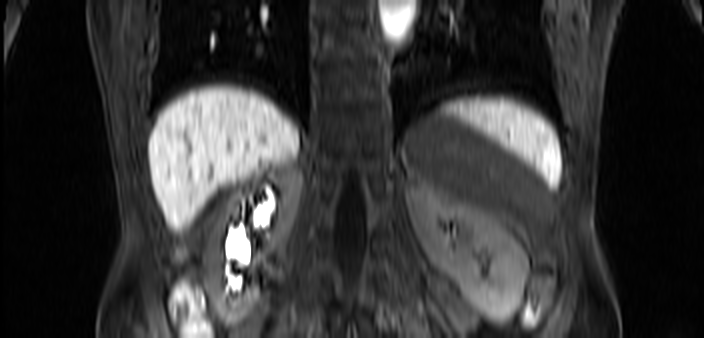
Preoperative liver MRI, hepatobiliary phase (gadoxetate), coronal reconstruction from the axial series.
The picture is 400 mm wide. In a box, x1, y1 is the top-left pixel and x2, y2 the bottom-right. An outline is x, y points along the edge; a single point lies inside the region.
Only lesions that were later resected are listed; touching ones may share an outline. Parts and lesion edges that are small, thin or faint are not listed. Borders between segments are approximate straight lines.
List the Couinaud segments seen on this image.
S2, S3, S6 and S7.
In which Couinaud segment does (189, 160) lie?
S6.